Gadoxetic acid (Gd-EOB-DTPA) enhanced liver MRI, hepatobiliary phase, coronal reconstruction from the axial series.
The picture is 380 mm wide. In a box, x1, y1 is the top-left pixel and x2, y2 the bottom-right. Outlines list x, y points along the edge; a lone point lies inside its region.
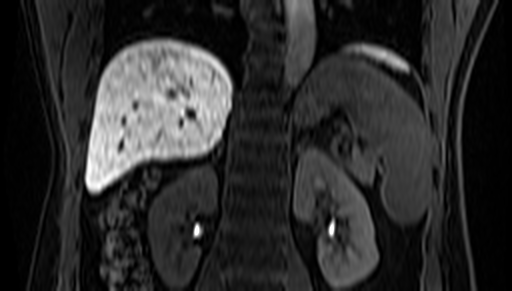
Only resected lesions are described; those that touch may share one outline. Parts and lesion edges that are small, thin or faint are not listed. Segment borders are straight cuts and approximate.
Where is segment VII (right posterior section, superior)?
Outline 139,40 182,40 184,44 194,44 197,49 203,49 205,53 215,57 229,77 229,104 96,104 100,82 114,57 128,49 131,44 137,44.
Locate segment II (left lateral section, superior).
Outline 351,44 376,44 379,49 387,49 389,53 399,57 409,71 405,72 403,68 395,68 393,64 387,64 385,60 377,60 375,56 367,56 365,52 351,52.
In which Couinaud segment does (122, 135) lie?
Segment VI (right posterior section, inferior).
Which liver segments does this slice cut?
Segments II, VI and VII.